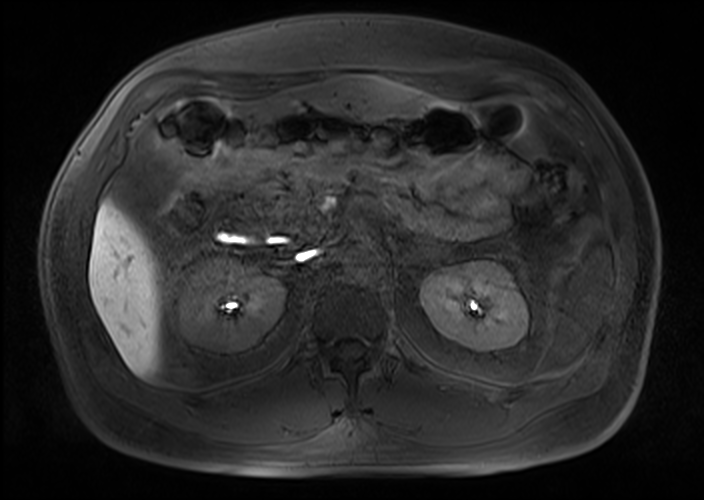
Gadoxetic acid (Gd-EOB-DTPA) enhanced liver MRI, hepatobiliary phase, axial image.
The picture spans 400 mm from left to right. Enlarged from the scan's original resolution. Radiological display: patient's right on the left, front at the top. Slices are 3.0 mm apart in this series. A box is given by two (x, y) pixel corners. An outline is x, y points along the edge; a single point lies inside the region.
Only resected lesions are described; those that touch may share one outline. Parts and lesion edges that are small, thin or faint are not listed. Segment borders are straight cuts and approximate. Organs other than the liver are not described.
Segment V (right anterior section, inferior) is seen at outline (108, 196) (115, 198) (131, 214) (145, 236) (157, 294) (157, 313) (109, 329) (94, 303) (90, 287) (92, 234) (100, 204). Segment VI (right posterior section, inferior) is seen at outline (154, 314) (157, 314) (157, 363) (149, 373) (136, 373) (116, 347) (110, 328).
No resected lesion lies on this slice.